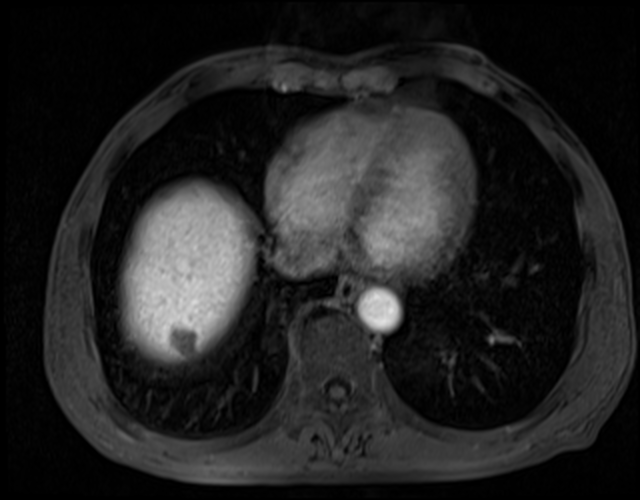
Liver MRI in the hepatobiliary phase after gadoxetic acid, transverse slice.
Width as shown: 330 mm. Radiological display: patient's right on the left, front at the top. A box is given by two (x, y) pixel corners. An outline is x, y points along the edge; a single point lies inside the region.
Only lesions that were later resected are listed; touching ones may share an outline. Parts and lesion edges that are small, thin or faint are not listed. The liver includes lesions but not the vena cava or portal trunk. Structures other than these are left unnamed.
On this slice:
- Liver: (122, 178)-(253, 359)
- Focal liver lesion: (170, 324)-(197, 357); 20 mm across on this slice; hypointense relative to the liver